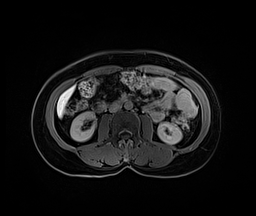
Gadoxetic acid (Gd-EOB-DTPA) enhanced liver MRI, hepatobiliary phase, axial image.
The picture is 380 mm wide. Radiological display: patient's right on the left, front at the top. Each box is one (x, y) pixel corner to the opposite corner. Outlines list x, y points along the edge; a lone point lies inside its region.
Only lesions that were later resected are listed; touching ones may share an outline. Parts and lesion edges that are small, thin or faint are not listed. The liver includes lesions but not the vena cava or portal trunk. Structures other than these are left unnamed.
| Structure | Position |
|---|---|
| liver | outline 71,87 73,87 73,90 72,91 71,94 69,96 69,97 67,99 66,102 63,106 63,108 62,109 62,111 61,112 61,116 59,116 58,115 58,113 57,112 57,105 58,104 59,98 64,92 65,92 |
| right paraspinal muscle group (erector spinae) | outline 109,145 116,149 122,146 125,151 124,155 116,164 109,164 101,160 99,162 102,165 101,166 95,165 88,162 81,155 81,152 84,150 100,149 |
| left paraspinal muscle group (erector spinae) | outline 131,145 136,149 145,145 160,150 171,150 172,157 163,166 150,166 149,164 153,163 151,159 142,165 138,165 131,154 |